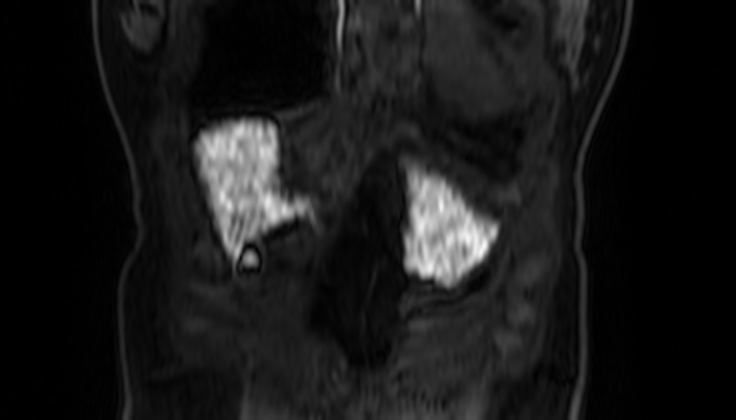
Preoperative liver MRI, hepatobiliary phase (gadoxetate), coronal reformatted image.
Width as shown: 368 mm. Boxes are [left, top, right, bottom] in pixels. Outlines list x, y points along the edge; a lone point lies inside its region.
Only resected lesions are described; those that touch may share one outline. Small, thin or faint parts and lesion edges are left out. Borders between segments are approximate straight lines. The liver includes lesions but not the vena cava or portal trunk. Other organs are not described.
The liver is seen at [206, 120, 285, 255] and [406, 188, 489, 279].
No resected lesion lies on this slice.